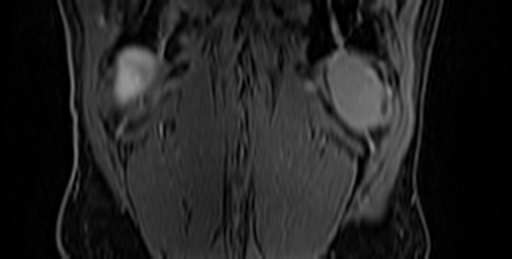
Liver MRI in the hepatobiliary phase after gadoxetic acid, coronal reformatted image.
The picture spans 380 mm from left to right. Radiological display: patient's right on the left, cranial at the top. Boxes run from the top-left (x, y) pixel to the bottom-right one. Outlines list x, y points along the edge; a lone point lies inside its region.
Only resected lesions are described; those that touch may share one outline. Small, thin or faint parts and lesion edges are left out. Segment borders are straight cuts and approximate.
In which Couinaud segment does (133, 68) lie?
Segment VII.
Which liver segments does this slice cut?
Segments VI and VII.